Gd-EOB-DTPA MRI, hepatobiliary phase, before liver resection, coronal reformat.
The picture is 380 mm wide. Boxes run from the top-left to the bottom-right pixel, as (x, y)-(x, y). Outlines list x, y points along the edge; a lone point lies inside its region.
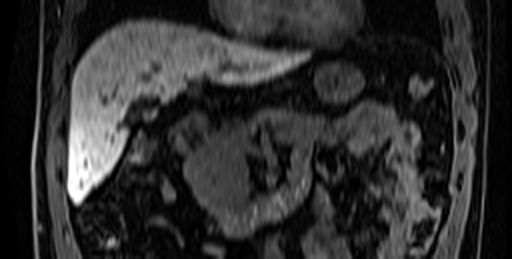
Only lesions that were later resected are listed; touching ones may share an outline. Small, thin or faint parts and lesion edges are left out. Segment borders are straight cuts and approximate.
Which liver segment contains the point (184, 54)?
Segment IV.
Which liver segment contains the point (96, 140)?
Segment V.
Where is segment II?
(208, 37)-(309, 80).
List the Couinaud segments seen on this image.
Segments II, IV, V and VIII.
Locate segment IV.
(154, 20)-(217, 100).